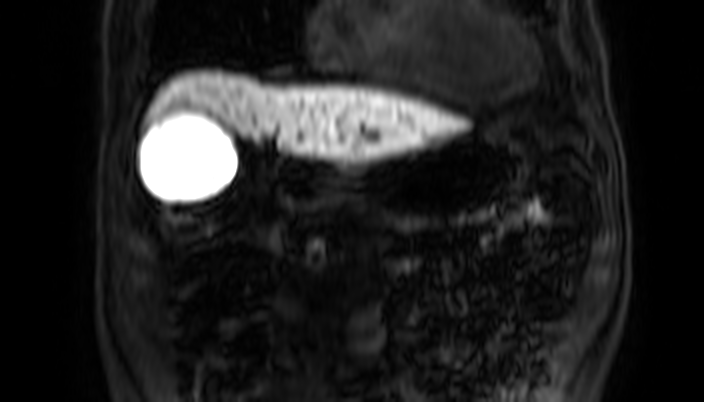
Liver MRI in the hepatobiliary phase after gadoxetic acid, coronal reformatted image.
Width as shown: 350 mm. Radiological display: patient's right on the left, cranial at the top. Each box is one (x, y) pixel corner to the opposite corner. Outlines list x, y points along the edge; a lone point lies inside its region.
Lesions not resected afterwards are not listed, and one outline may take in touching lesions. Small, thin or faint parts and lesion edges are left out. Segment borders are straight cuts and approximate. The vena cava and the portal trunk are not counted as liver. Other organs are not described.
Findings:
- Liver: (162, 72) to (467, 164)